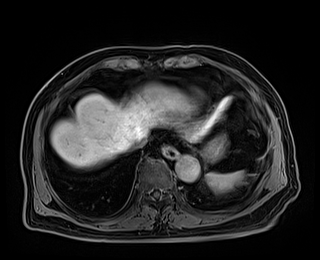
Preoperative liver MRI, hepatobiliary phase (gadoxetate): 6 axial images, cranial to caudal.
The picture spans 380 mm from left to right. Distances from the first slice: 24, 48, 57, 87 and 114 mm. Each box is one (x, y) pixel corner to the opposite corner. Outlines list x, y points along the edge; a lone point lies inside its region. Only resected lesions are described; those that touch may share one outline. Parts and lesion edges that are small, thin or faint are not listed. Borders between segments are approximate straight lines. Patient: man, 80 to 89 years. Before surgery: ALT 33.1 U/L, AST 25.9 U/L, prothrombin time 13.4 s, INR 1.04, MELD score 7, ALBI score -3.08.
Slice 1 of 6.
Shows segments 2, 4, 7 and 8.
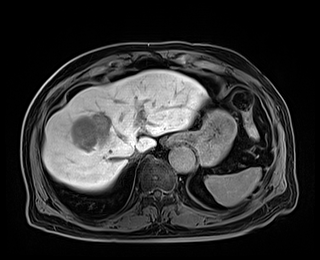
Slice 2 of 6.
Shows segments 1, 2, 4, 7 and 8. Focal liver lesion at (72, 111) to (112, 153), lying in segment 8, 54 mm across on this slice, hypointense to the surrounding liver.
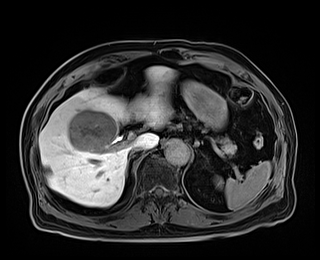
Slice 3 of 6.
Shows segments 1, 3, 4, 5 and 6. Focal liver lesion at (68, 109) to (116, 153), lying in segment 5, 60 mm across on this slice, hypointense to the surrounding liver.
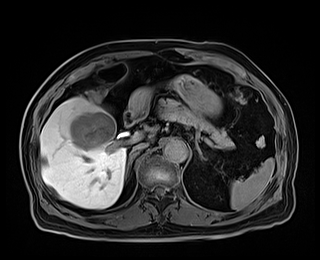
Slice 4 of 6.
Shows segments 5 and 6. Focal liver lesion at (70, 112) to (116, 150), in segment 5, longest diameter 57 mm here, darker than the surrounding parenchyma.
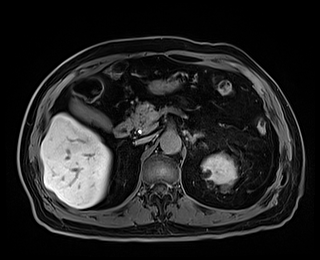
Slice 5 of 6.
Shows segments 5 and 6.
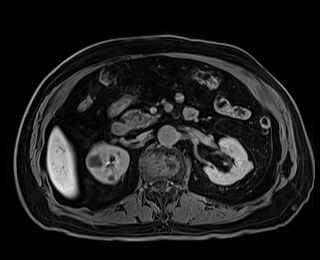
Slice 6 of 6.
Shows the liver.
Impression: focal liver lesion in segments 5 and 8, up to 62 mm across; later resected. Histology of the resected specimen: hepatocellular carcinoma.
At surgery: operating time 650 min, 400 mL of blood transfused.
No post-hepatectomy liver failure of grade B or C was recorded.